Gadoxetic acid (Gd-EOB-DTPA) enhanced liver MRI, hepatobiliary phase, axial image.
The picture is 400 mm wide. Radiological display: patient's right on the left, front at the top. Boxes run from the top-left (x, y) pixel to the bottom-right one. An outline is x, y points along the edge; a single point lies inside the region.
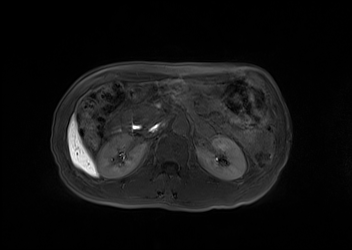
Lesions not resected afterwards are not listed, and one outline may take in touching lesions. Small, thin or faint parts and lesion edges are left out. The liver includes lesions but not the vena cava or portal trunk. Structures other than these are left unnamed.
The liver occupies outline 73,113 74,113 75,120 77,123 77,131 80,136 80,140 85,148 87,154 95,166 97,176 92,176 84,169 78,167 73,162 71,157 68,141 68,130 70,119. The right back muscle group (paraspinal) lies at (142, 185). The left back muscle group (paraspinal) is seen at (196, 189).
No resected lesion lies on this slice.